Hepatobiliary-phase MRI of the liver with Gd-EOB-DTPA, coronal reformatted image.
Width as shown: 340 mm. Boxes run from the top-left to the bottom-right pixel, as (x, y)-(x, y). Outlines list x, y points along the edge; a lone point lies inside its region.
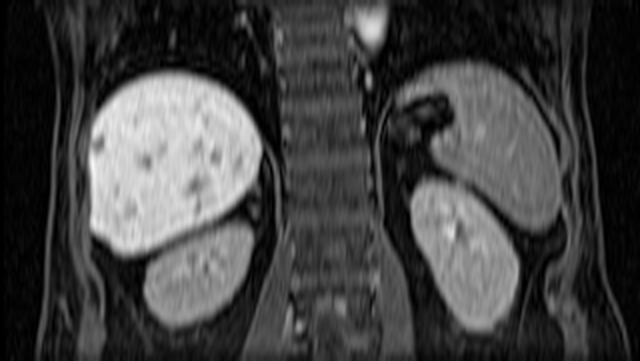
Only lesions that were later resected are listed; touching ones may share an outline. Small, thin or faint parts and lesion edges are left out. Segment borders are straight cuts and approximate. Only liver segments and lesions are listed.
Segment VI lies at (137, 203). Segment VII is seen at (158, 118). Focal liver lesion 1 occupies (92, 135)-(107, 157), lying in segment VII, 13 mm across on this slice. Focal liver lesion 2 lies at (138, 152)-(155, 174), lying in segment VI, longest diameter 13 mm here.